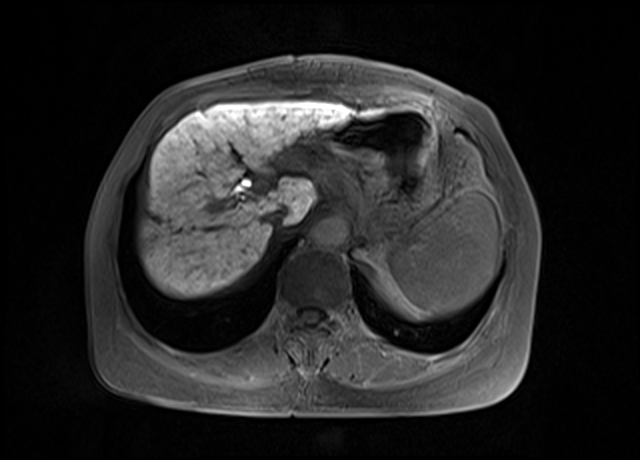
Gd-EOB-DTPA MRI, hepatobiliary phase, before liver resection, transverse slice.
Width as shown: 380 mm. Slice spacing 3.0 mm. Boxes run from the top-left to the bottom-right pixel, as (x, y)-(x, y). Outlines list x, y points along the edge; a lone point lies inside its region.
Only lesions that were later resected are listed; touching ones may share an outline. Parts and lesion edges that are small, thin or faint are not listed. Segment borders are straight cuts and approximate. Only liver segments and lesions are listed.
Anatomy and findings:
- Segment I: (258, 178)-(315, 223)
- Segment III: outline (260, 102) (339, 104) (349, 110) (349, 115) (331, 125) (316, 125) (300, 131) (268, 155) (259, 167) (252, 167) (246, 163) (230, 124) (216, 106)
- Segment IV: outline (214, 106) (229, 124) (239, 146) (239, 151) (235, 147) (229, 150) (233, 165) (239, 170) (237, 177) (229, 183) (222, 183) (160, 147) (164, 136) (180, 120)
- Segment VII: (144, 218)-(269, 295)
- Segment VIII: outline (158, 148) (185, 160) (225, 184) (225, 193) (213, 202) (216, 212) (229, 212) (242, 206) (257, 206) (261, 213) (251, 219) (203, 225) (172, 225) (144, 231) (148, 202) (152, 193) (152, 158)